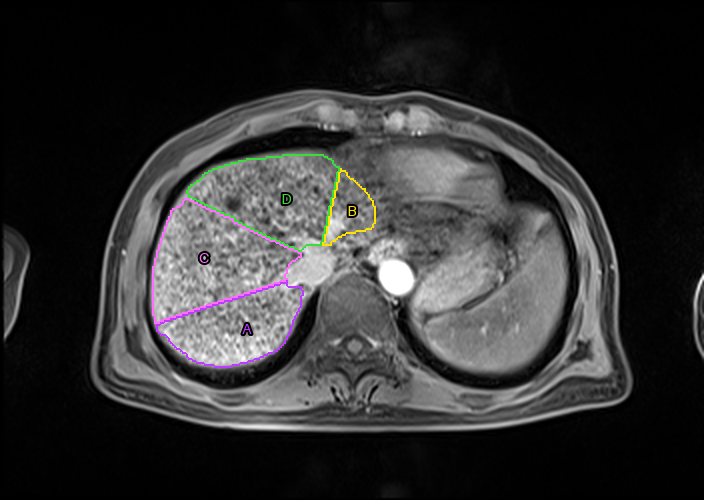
Gadoxetic acid (Gd-EOB-DTPA) enhanced liver MRI, hepatobiliary phase, axial slice, with lettered outlines.
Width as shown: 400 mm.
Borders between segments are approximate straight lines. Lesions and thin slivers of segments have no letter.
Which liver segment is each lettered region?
A: segment VII
B: segment II
C: segment VIII
D: segment IV